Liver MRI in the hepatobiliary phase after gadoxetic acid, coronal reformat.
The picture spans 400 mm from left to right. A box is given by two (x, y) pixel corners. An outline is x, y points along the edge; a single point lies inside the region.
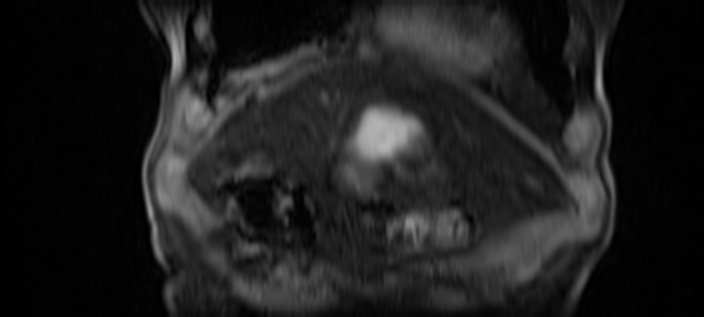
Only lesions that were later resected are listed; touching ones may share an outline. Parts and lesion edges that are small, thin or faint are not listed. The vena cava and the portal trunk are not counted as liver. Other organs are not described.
{"liver": "(356, 111)-(413, 157)"}